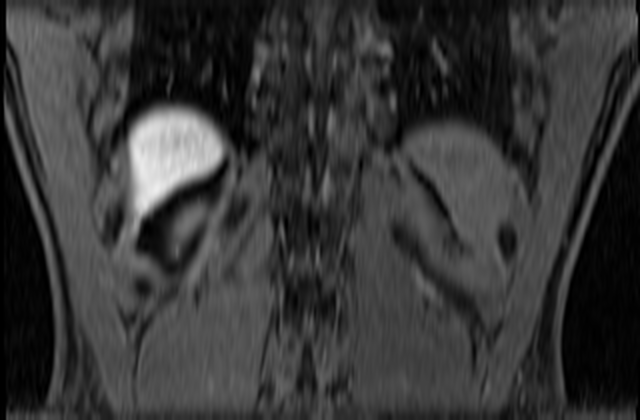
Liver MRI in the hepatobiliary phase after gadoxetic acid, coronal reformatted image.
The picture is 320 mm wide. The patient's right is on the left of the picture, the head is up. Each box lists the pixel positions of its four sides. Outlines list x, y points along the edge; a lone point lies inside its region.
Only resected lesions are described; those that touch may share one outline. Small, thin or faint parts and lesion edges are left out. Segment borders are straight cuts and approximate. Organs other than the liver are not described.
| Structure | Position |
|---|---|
| segment VI | left=136, top=182, right=175, bottom=209 |
| segment VII | left=130, top=112, right=221, bottom=181 |